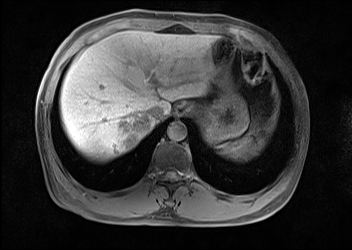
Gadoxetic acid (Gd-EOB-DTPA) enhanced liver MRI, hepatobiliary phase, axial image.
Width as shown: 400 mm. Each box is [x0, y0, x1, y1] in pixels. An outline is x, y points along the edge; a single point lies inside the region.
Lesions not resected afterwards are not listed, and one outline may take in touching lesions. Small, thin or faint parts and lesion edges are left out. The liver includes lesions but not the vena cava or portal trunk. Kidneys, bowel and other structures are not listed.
The liver is seen at outline 123,31 178,35 221,35 221,37 217,38 209,48 212,74 204,93 170,101 170,110 167,114 164,114 158,106 151,106 145,113 153,119 153,124 150,131 146,133 135,146 104,160 93,159 74,144 67,132 61,110 61,92 66,75 75,60 92,45. The spleen is seen at outline 247,141 250,141 251,143 254,145 254,151 248,152 244,156 231,156 229,153 227,153 227,150 230,146 239,146. The hepatic lesion lies at outline 142,115 150,117 151,129 135,146 125,151 115,138 118,133 116,126 118,122 123,119 130,120 136,116, 49 mm across on this slice, hypointense relative to the liver.